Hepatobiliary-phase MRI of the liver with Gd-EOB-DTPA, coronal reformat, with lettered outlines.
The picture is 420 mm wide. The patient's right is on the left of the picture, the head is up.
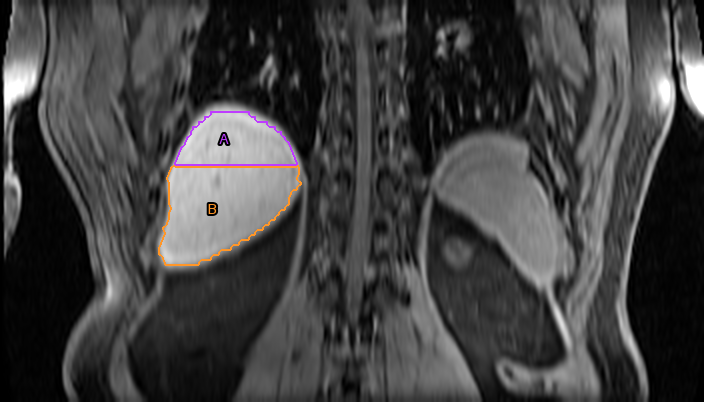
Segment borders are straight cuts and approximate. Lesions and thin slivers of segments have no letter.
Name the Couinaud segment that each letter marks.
A: Couinaud segment VII
B: Couinaud segment VI